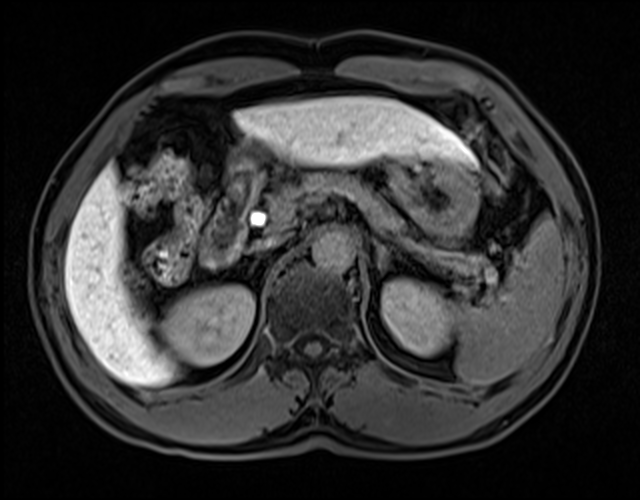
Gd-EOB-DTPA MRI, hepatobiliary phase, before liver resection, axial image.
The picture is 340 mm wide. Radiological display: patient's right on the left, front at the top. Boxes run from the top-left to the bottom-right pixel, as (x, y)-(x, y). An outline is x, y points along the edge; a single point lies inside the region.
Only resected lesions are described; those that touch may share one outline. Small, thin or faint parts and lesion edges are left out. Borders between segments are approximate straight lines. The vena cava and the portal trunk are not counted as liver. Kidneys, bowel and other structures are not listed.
The liver occupies outline (108, 166) (113, 170) (121, 204) (117, 279) (131, 313) (143, 324) (149, 345) (171, 366) (171, 377) (157, 385) (126, 381) (94, 355) (76, 325) (66, 293) (70, 230) (88, 190) and box (236, 96)-(471, 163). The spleen is seen at outline (544, 218) (551, 220) (557, 241) (561, 242) (561, 297) (553, 315) (535, 347) (515, 371) (483, 383) (464, 379) (456, 369) (460, 316) (464, 310) (493, 302) (508, 287) (510, 274) (514, 273) (528, 249) (530, 236). The right back muscle group (paraspinal) occupies (146, 372)-(307, 439). Left back muscle group (paraspinal): (320, 368)-(479, 437).
No lesion that was later resected is cut by this slice.